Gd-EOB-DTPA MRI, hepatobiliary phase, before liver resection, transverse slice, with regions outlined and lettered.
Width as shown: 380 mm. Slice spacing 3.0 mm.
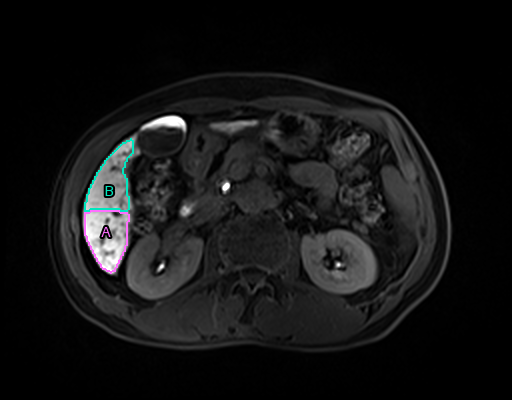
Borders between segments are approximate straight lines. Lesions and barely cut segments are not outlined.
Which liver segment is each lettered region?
A: Couinaud segment VI
B: Couinaud segment V